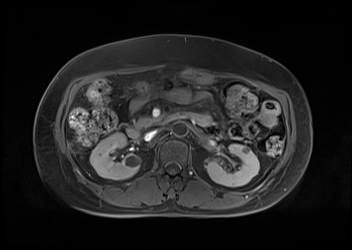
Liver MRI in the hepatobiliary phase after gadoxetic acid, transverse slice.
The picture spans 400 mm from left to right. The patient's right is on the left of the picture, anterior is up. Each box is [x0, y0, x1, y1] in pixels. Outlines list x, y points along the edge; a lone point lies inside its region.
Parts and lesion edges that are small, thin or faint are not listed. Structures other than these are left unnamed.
The right paraspinal musculature lies at outline 144,178 153,178 157,183 160,181 168,183 166,191 162,194 164,198 160,202 153,204 142,202 138,205 126,205 111,200 110,201 104,196 104,191 107,189 119,188 124,191. The left paraspinal musculature is seen at outline 190,180 198,181 206,186 216,197 232,193 241,196 242,200 225,206 184,205 178,202 179,196 175,184 181,183 184,188.